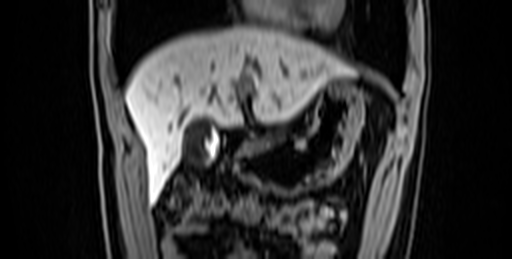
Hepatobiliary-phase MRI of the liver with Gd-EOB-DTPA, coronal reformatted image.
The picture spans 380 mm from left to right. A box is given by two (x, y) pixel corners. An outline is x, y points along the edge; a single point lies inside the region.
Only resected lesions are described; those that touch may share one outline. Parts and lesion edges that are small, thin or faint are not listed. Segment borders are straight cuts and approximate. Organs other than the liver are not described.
S2 occupies outline (247, 28) (276, 28) (278, 32) (288, 32) (290, 36) (298, 36) (300, 40) (312, 40) (327, 53) (339, 57) (345, 65) (353, 69) (353, 72) (251, 72) (246, 51). S3: outline (252, 73) (356, 73) (357, 75) (331, 76) (287, 120) (260, 120) (252, 112) (252, 102) (256, 95). S4: outline (237, 24) (242, 24) (245, 29) (245, 51) (251, 76) (243, 76) (235, 86) (241, 120) (237, 124) (220, 124) (218, 120) (202, 112) (202, 33) (221, 32) (223, 28) (235, 28). S5: outline (127, 93) (201, 94) (201, 112) (185, 126) (181, 138) (181, 156) (153, 201) (150, 201) (148, 154) (128, 108). S8 lies at outline (187, 32) (201, 33) (199, 92) (128, 92) (140, 61) (148, 53) (164, 45) (167, 40) (175, 40) (177, 36) (185, 36).